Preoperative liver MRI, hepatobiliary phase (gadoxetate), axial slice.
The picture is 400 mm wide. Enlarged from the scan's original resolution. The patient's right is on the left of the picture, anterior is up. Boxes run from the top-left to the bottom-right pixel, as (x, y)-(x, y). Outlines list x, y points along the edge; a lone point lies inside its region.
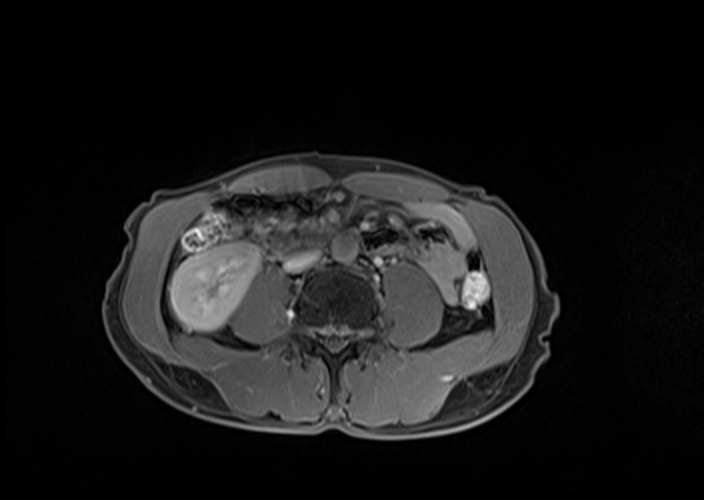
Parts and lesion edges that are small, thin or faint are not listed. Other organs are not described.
Right paraspinal muscle group: outline (280, 350) (287, 352) (285, 369) (288, 374) (296, 364) (319, 364) (327, 370) (329, 403) (317, 423) (288, 423) (279, 413) (248, 417) (238, 411) (218, 387) (216, 372) (222, 366) (255, 366). The left paraspinal muscle group occupies outline (390, 352) (397, 352) (410, 368) (433, 372) (449, 380) (451, 391) (421, 423) (358, 425) (350, 421) (350, 412) (342, 409) (344, 374) (354, 364) (371, 370).